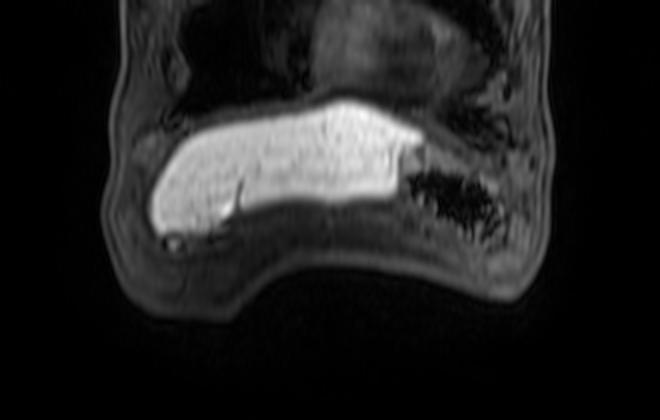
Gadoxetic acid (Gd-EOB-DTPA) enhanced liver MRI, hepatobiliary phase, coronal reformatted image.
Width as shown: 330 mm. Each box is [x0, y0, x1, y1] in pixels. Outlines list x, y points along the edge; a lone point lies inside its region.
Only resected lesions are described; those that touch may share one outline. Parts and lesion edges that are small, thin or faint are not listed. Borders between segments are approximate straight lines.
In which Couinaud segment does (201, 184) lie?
Couinaud segment IV.
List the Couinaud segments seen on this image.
Couinaud segments II, III and IV.
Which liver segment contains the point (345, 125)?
Couinaud segment II.